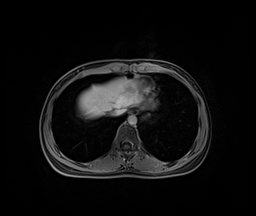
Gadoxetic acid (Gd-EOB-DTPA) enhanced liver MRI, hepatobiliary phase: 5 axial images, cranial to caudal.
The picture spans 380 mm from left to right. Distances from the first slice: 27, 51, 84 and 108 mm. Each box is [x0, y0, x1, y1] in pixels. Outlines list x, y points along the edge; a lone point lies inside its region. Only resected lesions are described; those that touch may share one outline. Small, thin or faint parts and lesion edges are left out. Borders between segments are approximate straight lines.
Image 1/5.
Cuts segments I, II, IV, VII and VIII. Hepatic lesion 1 at [124, 80, 142, 93], lying in segment II, measuring 29 mm on this slice.
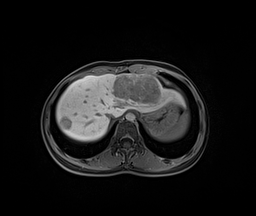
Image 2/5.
Cuts segments I, II, IV, VII and VIII. Hepatic lesion 1 at [113, 74, 161, 105], located in segment II with extension into segment IV, measuring 74 mm on this slice, hypointense to the surrounding liver. Hepatic lesion 2 at [60, 117, 71, 129], in segment VII, measuring 21 mm on this slice, hypointense relative to the liver.
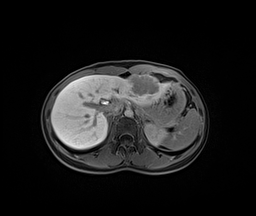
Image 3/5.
Cuts segments III, IV, V and VI. Hepatic lesion 1 at [129, 75, 158, 97], lying in segment III, longest diameter 48 mm here.
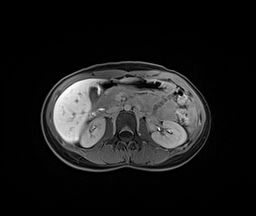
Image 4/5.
Cuts segments V and VI.
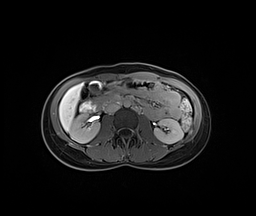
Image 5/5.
Cuts the liver.
Overall: hepatic lesion 1 in segment II, partly also segment III, up to 75 mm across; hepatic lesion 2 in segment VII, up to 21 mm across; later resected.